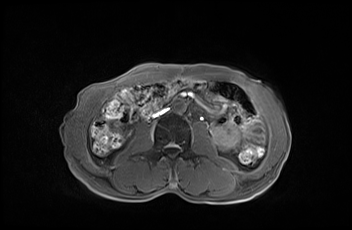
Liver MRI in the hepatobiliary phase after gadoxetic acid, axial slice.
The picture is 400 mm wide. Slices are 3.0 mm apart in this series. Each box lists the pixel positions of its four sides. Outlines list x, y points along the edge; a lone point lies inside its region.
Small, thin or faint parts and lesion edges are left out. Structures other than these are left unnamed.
The right paraspinal muscle group (erector spinae) lies at outline (138, 162) (146, 163) (149, 168) (156, 167) (159, 164) (163, 165) (165, 167) (165, 173) (163, 176) (164, 183) (147, 191) (142, 190) (135, 185) (134, 191) (121, 188) (114, 179) (115, 171) (127, 164) (135, 164). The left paraspinal muscle group (erector spinae) occupies outline (203, 163) (211, 164) (230, 173) (233, 178) (232, 186) (228, 190) (218, 193) (212, 193) (207, 188) (197, 192) (184, 190) (180, 184) (181, 177) (178, 170) (179, 167) (184, 164) (195, 167).